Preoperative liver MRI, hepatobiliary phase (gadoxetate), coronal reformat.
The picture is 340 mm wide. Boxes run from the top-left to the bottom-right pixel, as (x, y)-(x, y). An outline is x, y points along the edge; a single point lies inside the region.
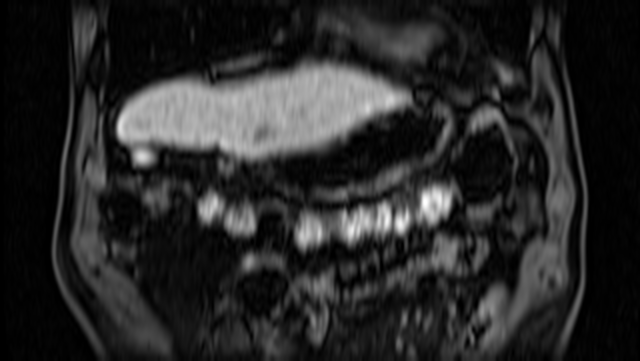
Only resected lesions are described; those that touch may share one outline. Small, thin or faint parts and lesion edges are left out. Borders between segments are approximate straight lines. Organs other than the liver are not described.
{"segment II": "outline (307, 62) (368, 68) (387, 85) (404, 85) (413, 105) (387, 106) (384, 112) (361, 117) (348, 134) (335, 134) (332, 140) (222, 140) (223, 135) (252, 130) (280, 107) (282, 91) (290, 88) (292, 69) (304, 68)", "segment III": "outline (221, 141) (325, 141) (325, 145) (318, 151) (299, 151) (296, 157) (231, 157) (228, 151) (220, 150)", "segment IV": "outline (167, 73) (192, 73) (213, 85) (252, 85) (261, 73) (288, 73) (289, 88) (260, 123) (240, 134) (223, 134) (219, 146) (175, 146) (172, 140) (127, 146) (118, 125) (128, 97)"}
This slice passes through no resected lesion.